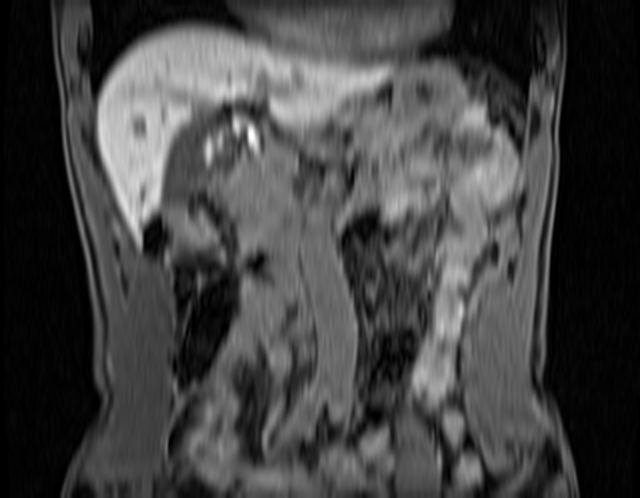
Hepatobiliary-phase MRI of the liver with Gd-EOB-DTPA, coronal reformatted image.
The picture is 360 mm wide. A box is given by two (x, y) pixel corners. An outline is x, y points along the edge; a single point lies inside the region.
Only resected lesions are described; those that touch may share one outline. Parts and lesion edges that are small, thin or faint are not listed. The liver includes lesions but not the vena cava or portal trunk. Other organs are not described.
{"liver": "outline (173, 25) (220, 25) (237, 37) (258, 37) (277, 56) (348, 56) (351, 62) (393, 66) (378, 92) (351, 99) (340, 117) (309, 123) (306, 130) (277, 130) (268, 105) (259, 107) (258, 117) (201, 117) (189, 123) (167, 150) (163, 197) (141, 225) (143, 241) (133, 242) (94, 135) (94, 101) (135, 37) (170, 31)", "lesion": "outline (133, 112) (142, 112) (143, 113) (147, 129) (149, 132) (148, 136) (135, 136) (134, 132) (130, 129) (130, 119); longest diameter 16 mm here; darker than the surrounding parenchyma"}